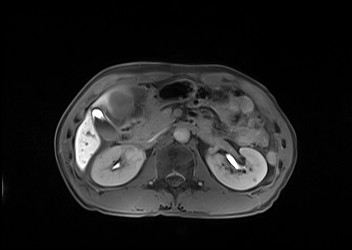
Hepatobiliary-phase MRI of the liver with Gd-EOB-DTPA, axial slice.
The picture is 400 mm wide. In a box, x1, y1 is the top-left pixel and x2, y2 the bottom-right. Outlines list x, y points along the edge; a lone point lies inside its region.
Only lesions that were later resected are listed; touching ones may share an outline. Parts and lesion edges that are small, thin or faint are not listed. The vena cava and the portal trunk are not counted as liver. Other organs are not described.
{"liver": "outline 89,111 90,111 90,119 93,127 100,138 100,144 90,156 84,170 82,171 76,163 75,139 77,129 87,116 and point (118, 100)", "right paraspinal muscle group": "outline 130,188 149,190 156,193 164,191 170,194 171,201 168,206 160,205 156,209 126,209 109,206 99,199 100,196 107,191 126,190", "left paraspinal muscle group": "outline 208,191 247,196 252,201 247,206 239,209 212,211 187,210 184,209 177,200 179,195 185,192 188,192 192,196 196,192", "hepatic lesion": "outline 113,91 122,91 130,95 134,100 134,110 129,116 118,117 113,114 108,101 108,96; longest diameter 35 mm here; hypointense to the surrounding liver"}